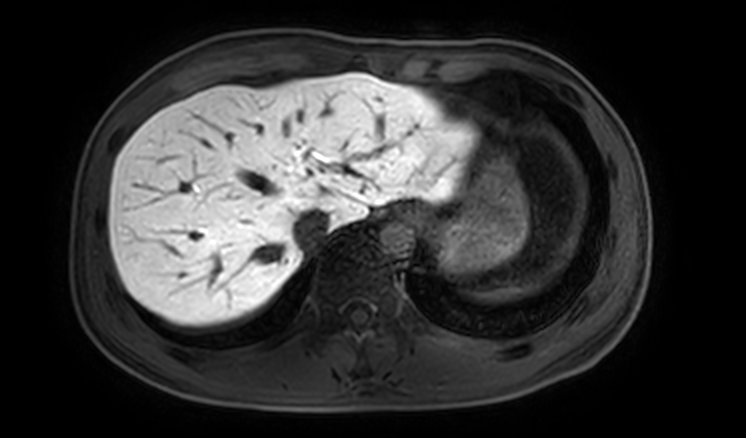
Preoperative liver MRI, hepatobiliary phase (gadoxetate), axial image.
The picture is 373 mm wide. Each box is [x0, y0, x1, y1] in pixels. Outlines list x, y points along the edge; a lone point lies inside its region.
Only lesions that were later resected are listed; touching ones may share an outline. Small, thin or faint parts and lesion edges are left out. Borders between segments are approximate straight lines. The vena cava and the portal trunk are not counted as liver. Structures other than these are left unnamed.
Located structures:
- Liver: outline 342,72 417,88 439,98 448,122 477,126 477,149 453,195 374,205 365,221 344,223 325,239 330,218 310,207 295,224 299,269 235,323 198,325 138,305 116,261 112,198 116,162 144,122 212,86